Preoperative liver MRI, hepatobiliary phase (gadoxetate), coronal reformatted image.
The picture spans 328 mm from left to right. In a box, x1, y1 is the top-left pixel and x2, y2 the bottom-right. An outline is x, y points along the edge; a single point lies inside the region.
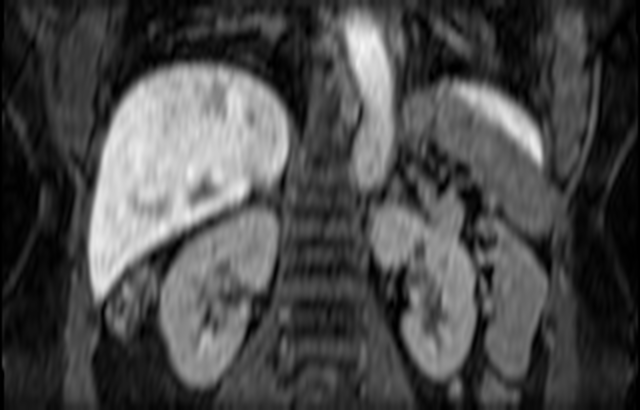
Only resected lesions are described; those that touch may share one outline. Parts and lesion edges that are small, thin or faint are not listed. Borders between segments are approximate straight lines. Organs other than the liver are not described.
Findings:
- Segment 2: outline 457,89 502,89 511,103 518,103 527,116 535,117 543,156 532,156 530,149 523,149 520,142 513,142 500,122 491,122 488,115 479,115 476,108 470,107 464,95 456,94
- Segment 6: outline 101,157 284,157 285,162 280,183 257,183 248,197 231,204 228,211 213,211 210,218 183,224 180,231 133,259 102,300 93,300 86,254
- Segment 7: outline 169,62 224,62 227,68 248,68 261,82 270,82 273,94 283,97 289,124 286,157 104,156 112,123 122,123 125,116 136,116 144,107 135,102 132,83 147,68 166,68
- Segment 8: outline 127,89 131,89 131,94 133,96 135,90 133,100 135,103 142,103 143,107 137,110 136,115 125,115 122,122 111,122 110,117 114,114 114,110 118,107 118,104 123,102
No lesion that was later resected is cut by this slice.